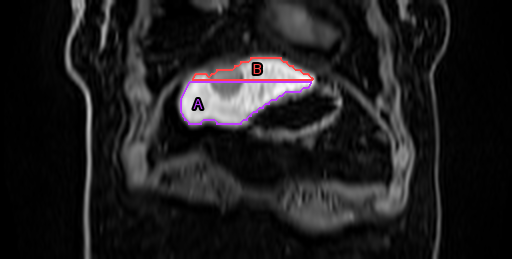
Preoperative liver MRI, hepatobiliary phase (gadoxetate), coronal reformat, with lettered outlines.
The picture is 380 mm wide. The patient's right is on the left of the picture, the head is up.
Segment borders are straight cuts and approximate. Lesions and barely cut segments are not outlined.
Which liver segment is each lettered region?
A: segment III (left lateral section, inferior)
B: segment II (left lateral section, superior)